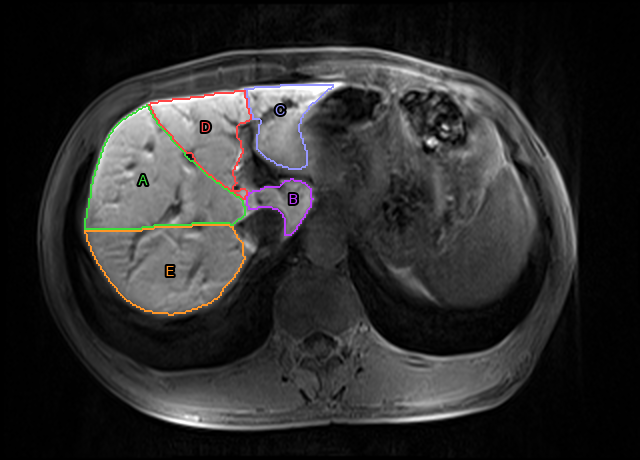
Preoperative liver MRI, hepatobiliary phase (gadoxetate), axial slice, with lettered outlines.
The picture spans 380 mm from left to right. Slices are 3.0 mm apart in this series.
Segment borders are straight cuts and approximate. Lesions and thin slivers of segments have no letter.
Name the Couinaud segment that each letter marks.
A: segment 8
B: segment 1
C: segment 3
D: segment 4
E: segment 7